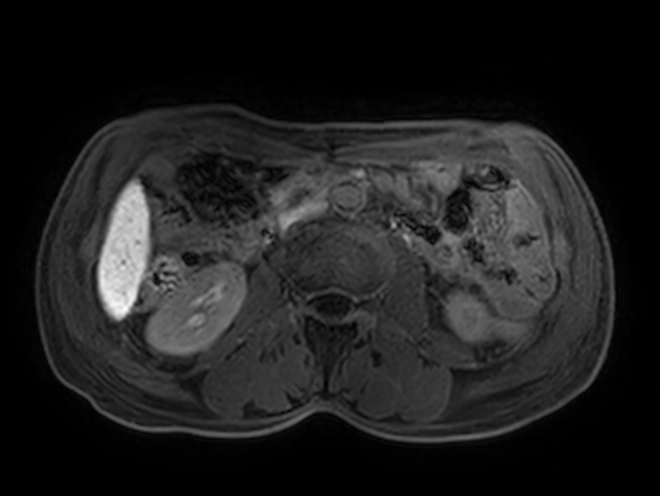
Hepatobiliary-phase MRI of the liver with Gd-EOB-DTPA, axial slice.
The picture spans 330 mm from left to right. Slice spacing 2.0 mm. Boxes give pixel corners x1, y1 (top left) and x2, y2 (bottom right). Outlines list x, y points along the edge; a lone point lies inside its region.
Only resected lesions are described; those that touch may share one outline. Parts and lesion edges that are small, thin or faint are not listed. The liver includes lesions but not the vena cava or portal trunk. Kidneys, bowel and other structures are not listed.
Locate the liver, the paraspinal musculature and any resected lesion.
The liver lies at outline 130,184 139,186 145,202 147,247 135,299 123,315 116,317 100,291 100,260 116,206. The right paraspinal musculature is seen at outline 266,320 277,320 279,327 261,359 283,360 288,348 305,346 309,383 299,397 285,390 291,404 285,411 268,411 250,399 239,415 214,413 204,401 206,376 243,354. Left paraspinal musculature: outline 384,342 415,354 426,368 439,366 449,372 449,401 437,415 429,419 404,419 401,413 372,417 358,409 360,398 350,397 342,383 344,368 356,350 369,350 373,367 379,368.
No lesion that was later resected is cut by this slice.